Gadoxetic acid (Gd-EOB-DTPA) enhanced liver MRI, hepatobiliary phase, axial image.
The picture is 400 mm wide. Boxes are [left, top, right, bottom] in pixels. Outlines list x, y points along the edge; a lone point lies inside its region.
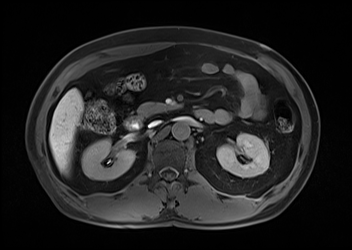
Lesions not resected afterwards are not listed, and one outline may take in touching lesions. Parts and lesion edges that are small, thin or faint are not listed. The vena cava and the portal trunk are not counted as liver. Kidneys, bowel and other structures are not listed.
On this slice:
- Liver: [49, 88, 82, 172]
- Right paraspinal muscle group: [86, 186, 166, 219]
- Left paraspinal muscle group: [172, 186, 253, 220]
This slice passes through no resected lesion.